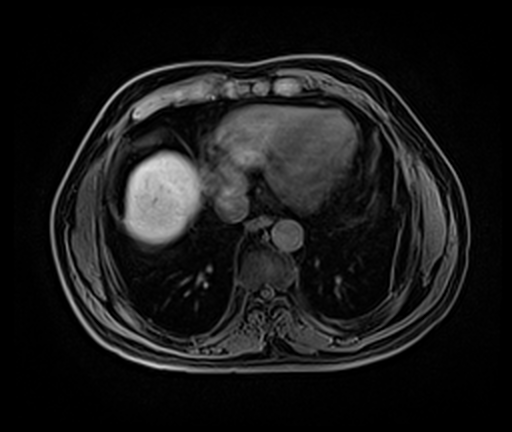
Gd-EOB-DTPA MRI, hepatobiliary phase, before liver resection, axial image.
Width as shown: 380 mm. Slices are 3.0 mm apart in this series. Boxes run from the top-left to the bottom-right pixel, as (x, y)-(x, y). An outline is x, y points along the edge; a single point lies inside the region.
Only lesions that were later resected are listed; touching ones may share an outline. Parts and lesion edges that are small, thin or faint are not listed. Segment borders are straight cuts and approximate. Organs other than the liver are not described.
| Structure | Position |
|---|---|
| S4 | outline (156, 152) (181, 154) (195, 170) (197, 191) (136, 175) (134, 170) (150, 154) |
| S7 | outline (182, 228) (183, 229) (173, 239) (168, 239) (167, 241) (162, 241) (161, 243) (154, 243) (153, 241) (142, 241) (141, 239) (136, 239) (136, 236) (147, 236) (148, 234) (157, 234) (158, 232) (169, 232) (170, 230) (181, 230) |
| S8 | outline (132, 174) (197, 192) (195, 209) (185, 222) (185, 227) (134, 237) (126, 225) (126, 196) |
No resected lesion lies on this slice.